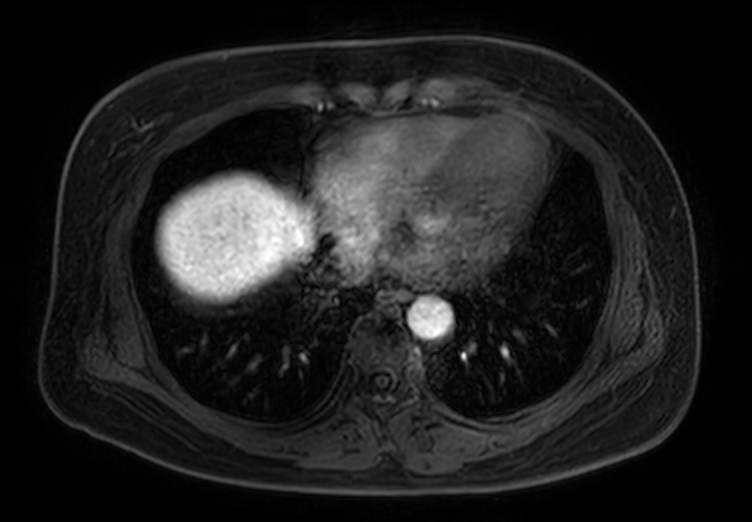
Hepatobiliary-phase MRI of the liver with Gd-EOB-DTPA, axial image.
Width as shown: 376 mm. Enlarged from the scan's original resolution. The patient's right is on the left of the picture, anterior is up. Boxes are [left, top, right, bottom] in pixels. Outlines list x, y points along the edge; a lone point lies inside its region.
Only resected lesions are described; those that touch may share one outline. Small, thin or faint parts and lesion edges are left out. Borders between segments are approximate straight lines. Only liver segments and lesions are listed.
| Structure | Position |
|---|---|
| segment 4 | outline 242,176 257,178 265,182 276,192 279,192 288,202 291,202 305,218 305,223 307,224 307,237 302,237 275,211 272,211 250,189 250,186 242,179 |
| segment 7 | outline 204,278 261,279 257,283 242,289 235,295 220,297 219,299 217,297 204,297 203,295 198,295 186,289 178,281 203,280 |
| segment 8 | outline 228,176 241,176 249,189 303,238 301,251 265,277 176,279 160,251 160,226 166,210 190,190 |
No lesion that was later resected is cut by this slice.